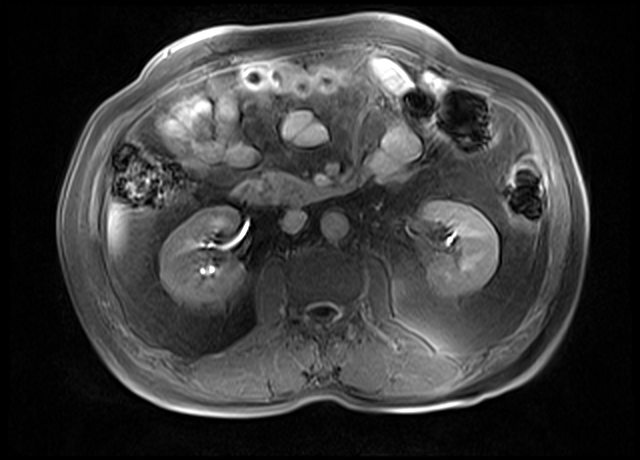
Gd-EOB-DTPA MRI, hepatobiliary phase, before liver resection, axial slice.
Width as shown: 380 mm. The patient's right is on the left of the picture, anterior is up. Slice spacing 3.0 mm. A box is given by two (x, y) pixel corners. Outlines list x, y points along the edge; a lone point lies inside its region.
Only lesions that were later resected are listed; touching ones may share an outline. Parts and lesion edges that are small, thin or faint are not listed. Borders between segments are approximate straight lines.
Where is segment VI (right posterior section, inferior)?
Outline (112, 202) (119, 202) (121, 204) (121, 229) (119, 230) (117, 241) (110, 245) (108, 243) (108, 210).
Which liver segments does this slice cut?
Segment VI.